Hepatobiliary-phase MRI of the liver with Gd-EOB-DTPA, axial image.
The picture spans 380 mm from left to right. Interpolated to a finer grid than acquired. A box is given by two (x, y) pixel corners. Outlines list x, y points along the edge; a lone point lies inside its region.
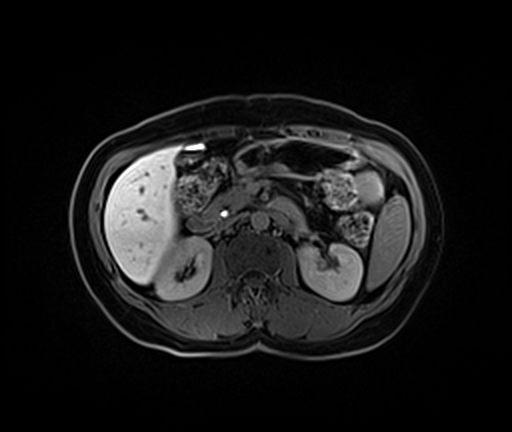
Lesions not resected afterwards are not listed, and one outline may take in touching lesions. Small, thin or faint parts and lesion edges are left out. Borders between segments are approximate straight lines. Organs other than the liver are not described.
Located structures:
- Segment V: outline (166, 148) (175, 148) (175, 177) (169, 190) (173, 221) (104, 217) (108, 196) (116, 180) (140, 158)
- Segment VI: outline (104, 218) (161, 220) (175, 224) (171, 241) (147, 283) (138, 283) (128, 277) (116, 261) (106, 239)